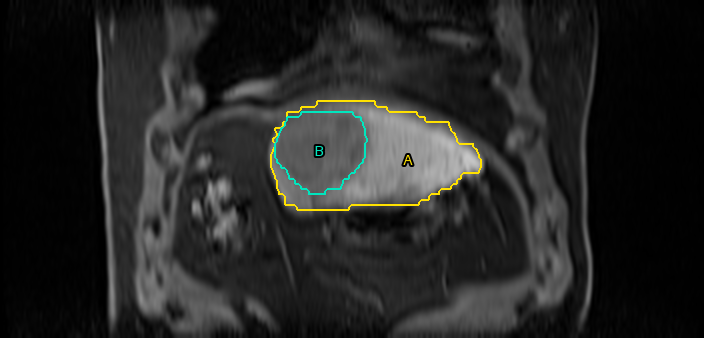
Hepatobiliary-phase MRI of the liver with Gd-EOB-DTPA, coronal reformat, with regions outlined and lettered.
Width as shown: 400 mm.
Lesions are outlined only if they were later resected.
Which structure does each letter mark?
A: liver
B: liver lesion (later resected)